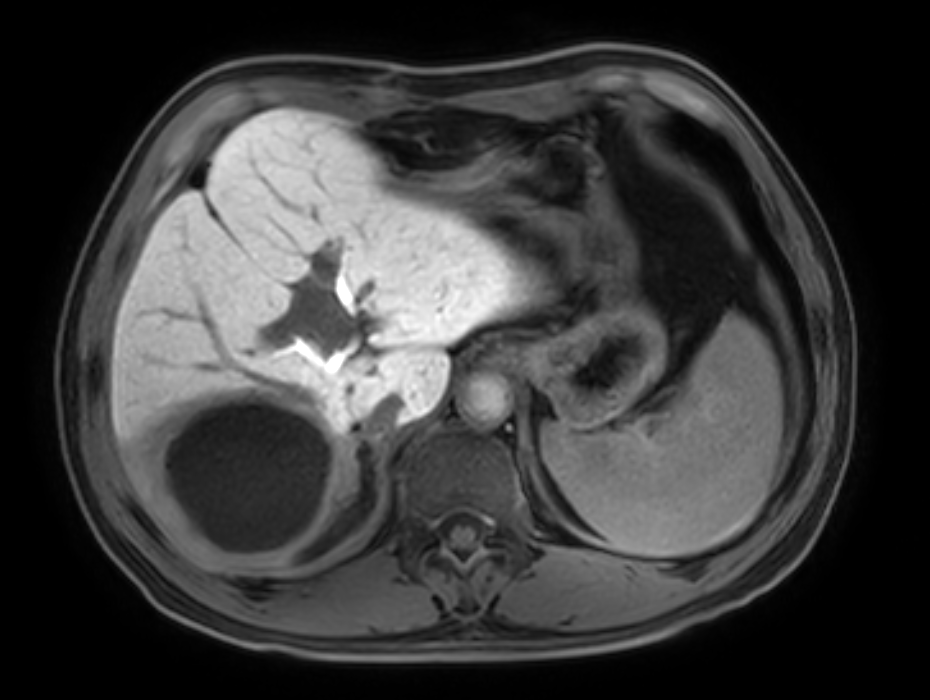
Gadoxetic acid (Gd-EOB-DTPA) enhanced liver MRI, hepatobiliary phase, transverse slice.
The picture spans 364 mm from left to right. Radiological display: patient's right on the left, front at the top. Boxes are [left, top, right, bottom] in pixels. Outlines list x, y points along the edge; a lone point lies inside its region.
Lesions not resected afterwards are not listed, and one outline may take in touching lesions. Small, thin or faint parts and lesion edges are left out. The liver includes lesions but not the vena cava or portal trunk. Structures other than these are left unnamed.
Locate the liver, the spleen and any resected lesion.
The liver is seen at [113, 107, 537, 559]. The spleen lies at outline 731,313 754,328 778,381 778,446 763,490 725,532 699,541 658,547 606,537 554,481 542,458 543,426 553,423 569,436 650,436 689,404 697,362. The hepatic lesion occupies [166, 401, 331, 553], longest diameter 65 mm here, hypointense to the surrounding liver.